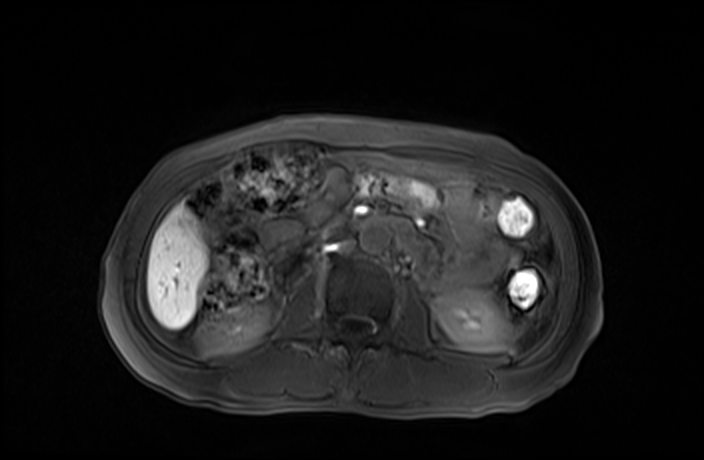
Liver MRI in the hepatobiliary phase after gadoxetic acid, transverse slice.
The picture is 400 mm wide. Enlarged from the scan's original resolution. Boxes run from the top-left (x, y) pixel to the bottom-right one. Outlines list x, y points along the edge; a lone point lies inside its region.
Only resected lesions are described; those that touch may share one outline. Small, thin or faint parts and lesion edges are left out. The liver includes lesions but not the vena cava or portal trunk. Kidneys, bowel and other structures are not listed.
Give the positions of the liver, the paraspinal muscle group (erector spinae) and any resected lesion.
The liver lies at outline 178,204 183,204 183,211 205,248 207,265 197,278 197,307 191,321 181,329 170,329 158,321 150,309 148,260 158,224. The right paraspinal muscle group (erector spinae) lies at (294, 370). Left paraspinal muscle group (erector spinae): (403, 378).